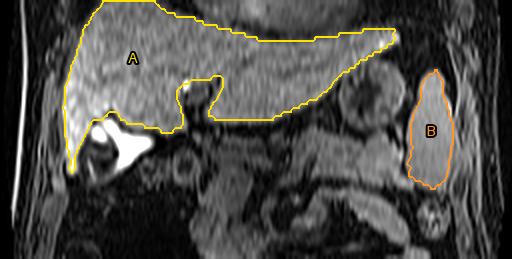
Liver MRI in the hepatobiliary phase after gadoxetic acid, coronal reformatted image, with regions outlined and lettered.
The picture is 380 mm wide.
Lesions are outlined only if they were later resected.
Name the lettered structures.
A: liver
B: spleen